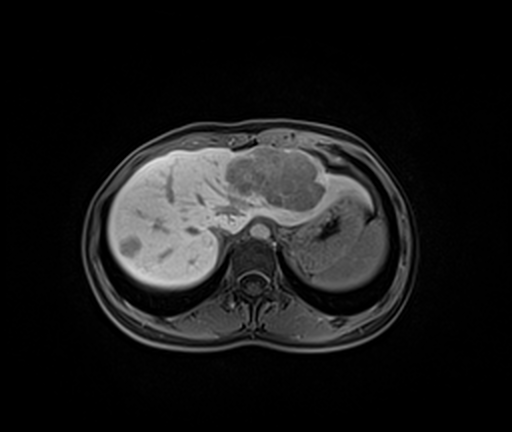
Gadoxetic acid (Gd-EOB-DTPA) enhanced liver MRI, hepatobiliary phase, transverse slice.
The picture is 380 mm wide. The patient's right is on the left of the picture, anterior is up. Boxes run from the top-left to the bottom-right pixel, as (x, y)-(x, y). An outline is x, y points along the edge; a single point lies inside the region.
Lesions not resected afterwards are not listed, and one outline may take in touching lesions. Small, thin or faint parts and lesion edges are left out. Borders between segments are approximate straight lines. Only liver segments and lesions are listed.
Segment 1: outline (236, 212) (241, 212) (242, 214) (247, 214) (249, 216) (249, 221) (239, 231) (230, 233) (227, 229) (224, 229) (218, 225) (218, 216) (220, 214) (235, 214). Segment 2 occupies outline (260, 146) (307, 152) (321, 164) (326, 174) (345, 176) (353, 180) (365, 192) (365, 199) (353, 193) (344, 193) (319, 213) (301, 221) (278, 221) (261, 213) (251, 217) (247, 213) (242, 213) (236, 197) (240, 152). Segment 4 occupies outline (204, 148) (227, 148) (232, 152) (239, 152) (235, 199) (226, 205) (221, 213) (216, 213) (206, 203) (202, 194) (170, 155) (170, 152) (176, 150) (193, 152). Segment 7 is seen at outline (170, 230) (211, 230) (217, 240) (217, 257) (213, 267) (201, 279) (189, 285) (162, 287) (140, 281) (126, 271) (116, 259) (108, 237) (108, 232). Segment 8 occupies outline (166, 154) (171, 156) (201, 194) (205, 203) (217, 214) (217, 225) (211, 229) (108, 231) (110, 210) (122, 186) (144, 164). Liver lesion 1: outline (124, 236) (137, 236) (141, 240) (141, 251) (137, 255) (124, 257) (120, 253) (120, 240), lying in segment 7, longest diameter 18 mm here, hypointense relative to the liver. Liver lesion 2: outline (254, 148) (291, 148) (303, 150) (313, 156) (321, 164) (325, 182) (325, 191) (319, 203) (299, 213) (280, 211) (271, 203) (266, 203) (259, 195) (242, 193) (232, 187) (228, 179) (230, 162) (238, 154), located in segment 2, measuring 75 mm on this slice, hypointense relative to the liver.